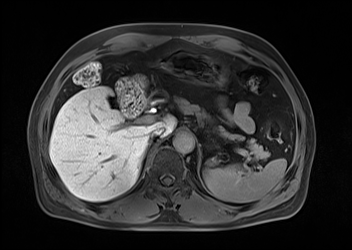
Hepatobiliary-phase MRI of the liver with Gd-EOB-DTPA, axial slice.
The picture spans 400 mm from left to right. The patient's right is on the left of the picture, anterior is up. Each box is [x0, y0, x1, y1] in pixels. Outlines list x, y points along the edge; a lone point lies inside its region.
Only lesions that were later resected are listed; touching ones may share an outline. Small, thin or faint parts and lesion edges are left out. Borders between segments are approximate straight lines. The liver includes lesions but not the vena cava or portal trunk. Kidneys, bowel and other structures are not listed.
On this slice:
- Liver: outline 99,86 105,86 114,92 107,96 109,107 118,111 128,126 149,126 162,122 166,115 172,115 176,118 176,126 165,137 160,137 164,127 148,133 137,180 128,189 107,200 89,201 75,196 66,188 51,161 49,144 55,118 68,99 83,90
- Spleen: outline 279,158 286,162 281,177 268,191 255,199 230,200 208,186 204,177 205,171 223,168 235,168 246,174 253,174 254,172 263,171 267,164
This slice passes through no resected lesion.